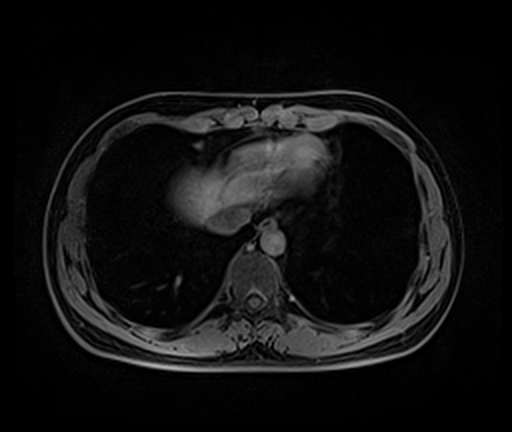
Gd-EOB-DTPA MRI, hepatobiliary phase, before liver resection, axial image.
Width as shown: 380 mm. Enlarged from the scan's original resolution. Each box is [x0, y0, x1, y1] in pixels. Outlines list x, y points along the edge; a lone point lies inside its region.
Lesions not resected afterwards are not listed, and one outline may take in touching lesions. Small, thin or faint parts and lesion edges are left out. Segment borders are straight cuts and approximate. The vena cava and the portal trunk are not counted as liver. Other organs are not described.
The liver lies at [176, 176, 235, 219].